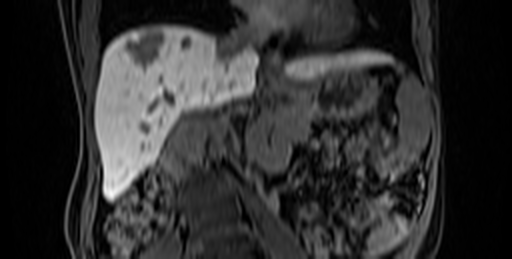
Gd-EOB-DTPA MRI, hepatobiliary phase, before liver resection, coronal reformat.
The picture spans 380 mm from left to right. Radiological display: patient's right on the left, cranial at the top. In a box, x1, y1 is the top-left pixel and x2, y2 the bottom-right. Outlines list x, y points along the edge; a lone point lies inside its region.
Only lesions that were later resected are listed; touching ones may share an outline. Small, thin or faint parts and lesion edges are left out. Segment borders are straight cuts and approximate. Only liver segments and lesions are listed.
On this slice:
- Segment I: outline 240,49 253,49 257,57 253,91 248,96 235,96 232,100 225,100 215,108 210,108 208,104 196,104 220,65 224,65
- Segment II: outline 356,49 377,49 389,59 384,64 366,64 364,68 330,68 328,72 319,72 306,80 289,76 286,71 286,65 300,61 302,57 332,57 334,53 354,53
- Segment VI: outline 98,101 189,101 169,126 155,160 139,169 125,189 115,197 106,197 104,193 104,163 96,132
- Segment VII: outline 143,24 184,24 186,28 200,28 202,32 213,37 211,51 201,61 195,83 191,86 191,100 96,99 102,61 108,45 123,32 131,32 133,28 141,28
- Segment VIII: outline 214,40 215,55 219,61 219,67 211,79 207,82 201,95 196,100 192,100 190,94 192,91 192,86 196,83 198,69 202,61 210,55
- Liver lesion: outline 137,28 160,28 165,33 165,39 157,49 159,55 156,60 151,61 148,68 143,68 141,64 131,64 130,53 122,51 122,45 127,40 134,39; in segment VII; measuring 35 mm on this slice; darker than the surrounding parenchyma